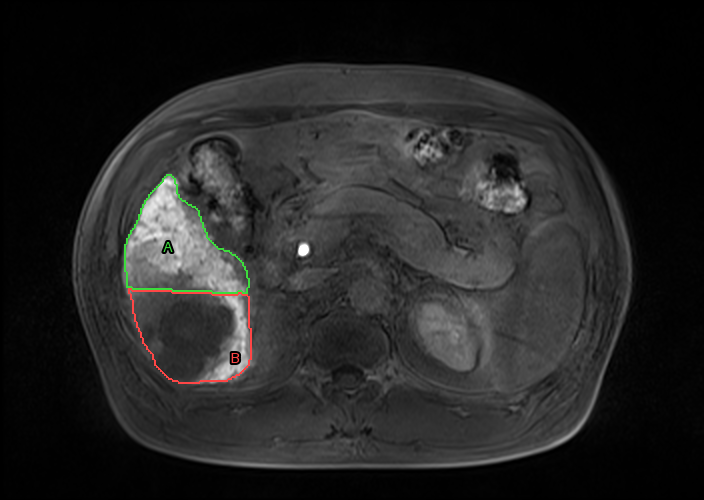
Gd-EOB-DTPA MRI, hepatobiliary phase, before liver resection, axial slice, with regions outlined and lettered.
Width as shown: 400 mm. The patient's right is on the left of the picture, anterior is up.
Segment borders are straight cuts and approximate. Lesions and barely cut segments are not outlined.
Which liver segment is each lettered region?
A: segment V
B: segment VI